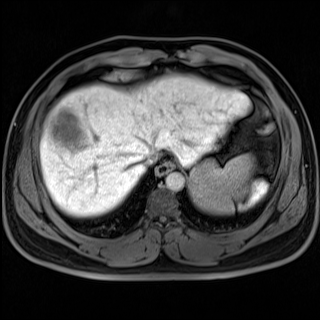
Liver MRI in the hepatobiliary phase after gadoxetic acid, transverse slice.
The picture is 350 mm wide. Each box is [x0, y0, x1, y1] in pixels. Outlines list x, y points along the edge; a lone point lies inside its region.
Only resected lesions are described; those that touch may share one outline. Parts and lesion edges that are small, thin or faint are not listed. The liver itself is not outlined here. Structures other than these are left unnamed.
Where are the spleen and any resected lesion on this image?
The spleen occupies [190, 154, 254, 212]. The hepatic lesion lies at [48, 106, 91, 153], 55 mm across on this slice.